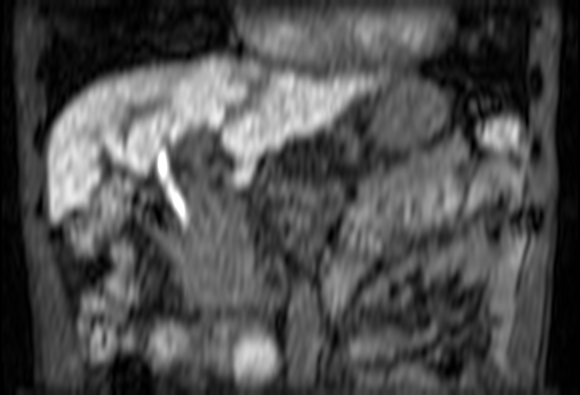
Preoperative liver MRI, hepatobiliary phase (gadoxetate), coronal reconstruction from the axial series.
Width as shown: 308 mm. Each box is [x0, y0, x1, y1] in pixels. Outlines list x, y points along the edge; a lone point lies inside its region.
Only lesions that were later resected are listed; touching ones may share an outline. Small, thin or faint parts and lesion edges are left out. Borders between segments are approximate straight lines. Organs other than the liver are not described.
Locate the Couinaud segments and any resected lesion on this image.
Segment 1 is seen at outline 232,158 235,165 253,165 251,176 247,177 245,179 244,183 227,183 226,182 226,172 228,169 228,166 232,162. Segment 2: outline 263,72 298,72 301,79 376,79 377,83 368,91 355,91 346,104 339,106 330,124 319,124 308,137 285,137 282,144 225,144 220,124 226,103 224,93 235,79 260,79. Segment 3: outline 226,145 267,145 267,149 260,151 254,164 235,164. Segment 4 occupies outline 197,59 224,59 235,74 223,93 219,124 203,124 200,131 167,137 146,170 127,170 108,157 122,143 136,110 142,67 194,66. Segment 5 lies at outline 48,165 99,165 99,182 87,192 84,203 73,203 62,216 51,216. Segment 8 lies at outline 115,72 139,73 135,110 127,120 121,143 109,150 107,157 101,157 99,164 48,164 54,126 66,106 89,86 96,86 99,79 112,79.